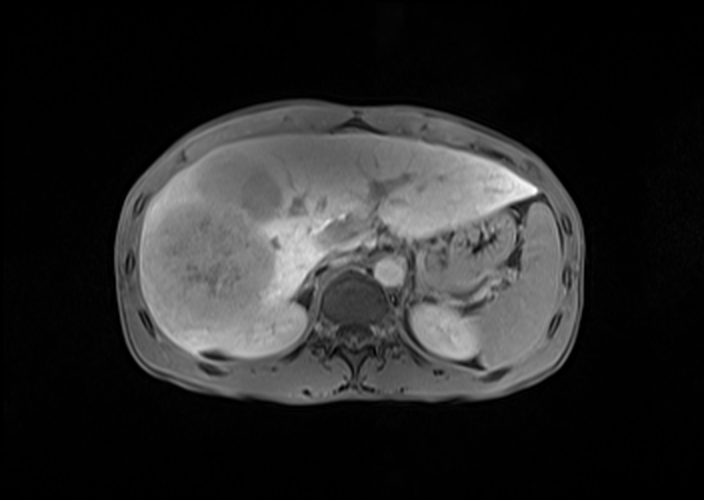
Gadoxetic acid (Gd-EOB-DTPA) enhanced liver MRI, hepatobiliary phase, transverse slice.
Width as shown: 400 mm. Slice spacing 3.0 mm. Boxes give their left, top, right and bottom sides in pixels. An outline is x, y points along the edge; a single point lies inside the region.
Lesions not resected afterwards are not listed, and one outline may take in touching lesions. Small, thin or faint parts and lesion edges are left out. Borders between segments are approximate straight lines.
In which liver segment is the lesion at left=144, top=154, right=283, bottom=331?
Segment VII, partly also segment VIII.
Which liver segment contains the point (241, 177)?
Segment VIII.
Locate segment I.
Outline (366, 232) (377, 232) (379, 234) (379, 243) (375, 247) (366, 249) (365, 247) (358, 245) (357, 247) (353, 248) (353, 251) (330, 253) (332, 248) (335, 248) (336, 246) (339, 246) (340, 244) (343, 244) (356, 236) (361, 236).
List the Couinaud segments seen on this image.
Segments I, III, IV, VII and VIII.
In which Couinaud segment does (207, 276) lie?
Segment VII.